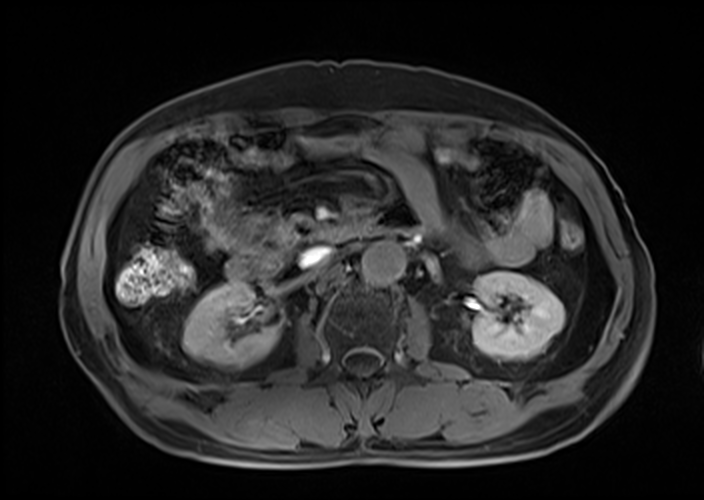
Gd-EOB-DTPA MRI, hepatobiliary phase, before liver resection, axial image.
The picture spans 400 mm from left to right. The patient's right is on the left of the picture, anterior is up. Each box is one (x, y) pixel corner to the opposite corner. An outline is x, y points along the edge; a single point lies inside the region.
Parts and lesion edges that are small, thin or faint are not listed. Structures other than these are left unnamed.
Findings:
- Right paraspinal muscle group: (216, 390) to (359, 449)
- Left paraspinal muscle group: (368, 384) to (519, 443)